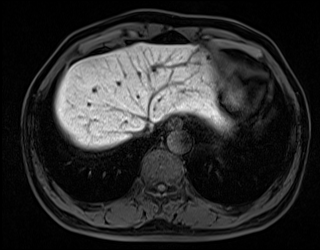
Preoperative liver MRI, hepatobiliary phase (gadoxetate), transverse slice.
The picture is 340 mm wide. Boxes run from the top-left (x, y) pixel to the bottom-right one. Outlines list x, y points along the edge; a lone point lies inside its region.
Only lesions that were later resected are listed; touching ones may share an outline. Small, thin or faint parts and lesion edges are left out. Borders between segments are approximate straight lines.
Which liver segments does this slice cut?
S2, S4, S7 and S8.
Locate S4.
Outline 140,42 154,44 156,121 152,120 147,122 142,119 78,63 79,61 89,57 122,50.
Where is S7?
Outline 63,133 131,134 132,136 106,148 90,149 80,146 65,136.
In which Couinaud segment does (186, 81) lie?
S2.
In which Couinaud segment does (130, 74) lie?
S4.